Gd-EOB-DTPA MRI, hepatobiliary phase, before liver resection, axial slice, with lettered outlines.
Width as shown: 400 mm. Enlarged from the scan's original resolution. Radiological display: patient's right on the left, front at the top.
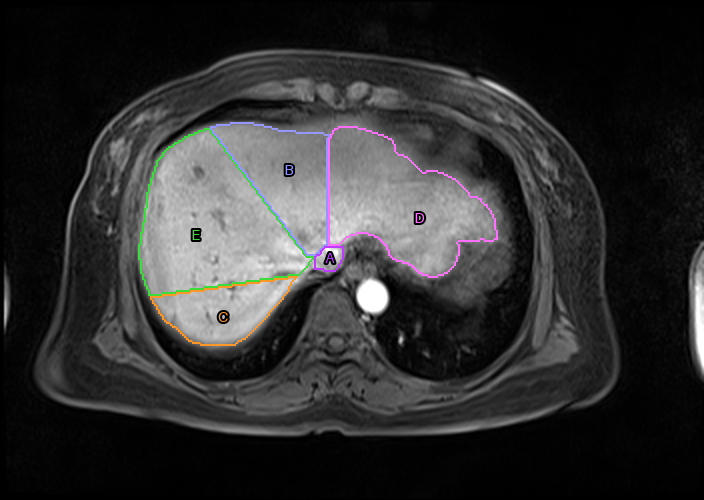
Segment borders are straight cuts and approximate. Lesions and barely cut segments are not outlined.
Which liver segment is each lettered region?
A: segment I
B: segment IV
C: segment VII
D: segment II
E: segment VIII